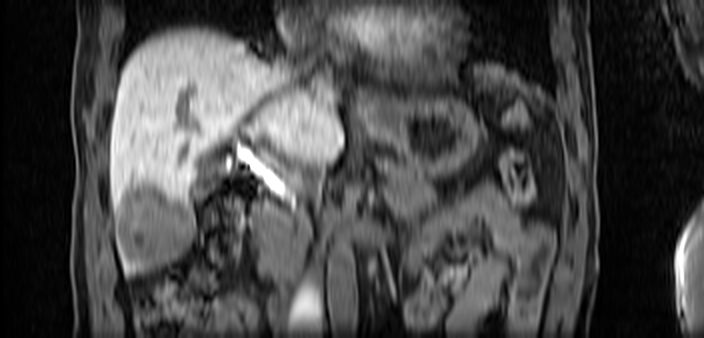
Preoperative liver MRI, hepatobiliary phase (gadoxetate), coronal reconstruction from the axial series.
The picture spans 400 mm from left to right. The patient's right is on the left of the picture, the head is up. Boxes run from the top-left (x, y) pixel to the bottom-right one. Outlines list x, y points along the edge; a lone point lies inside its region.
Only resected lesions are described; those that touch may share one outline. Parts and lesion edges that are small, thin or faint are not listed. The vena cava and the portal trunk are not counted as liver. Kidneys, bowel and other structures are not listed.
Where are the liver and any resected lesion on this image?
The liver is seen at outline 161,26 216,26 273,69 300,74 301,85 333,85 343,146 324,168 293,168 280,147 203,152 205,167 189,186 195,241 182,258 169,258 162,268 135,268 127,279 110,199 110,122 126,59. Liver lesion: outline 136,180 151,180 153,185 167,191 167,199 173,206 182,206 193,217 191,225 195,241 182,258 169,258 162,268 131,268 116,236 120,207, measuring 52 mm on this slice, darker than the surrounding parenchyma.